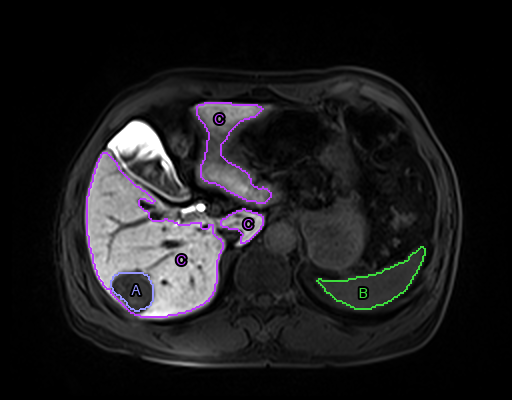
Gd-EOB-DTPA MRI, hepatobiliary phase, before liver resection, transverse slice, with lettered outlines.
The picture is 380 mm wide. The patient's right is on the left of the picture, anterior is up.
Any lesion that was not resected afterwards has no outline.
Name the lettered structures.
A: lesion (later resected)
B: spleen
C: liver